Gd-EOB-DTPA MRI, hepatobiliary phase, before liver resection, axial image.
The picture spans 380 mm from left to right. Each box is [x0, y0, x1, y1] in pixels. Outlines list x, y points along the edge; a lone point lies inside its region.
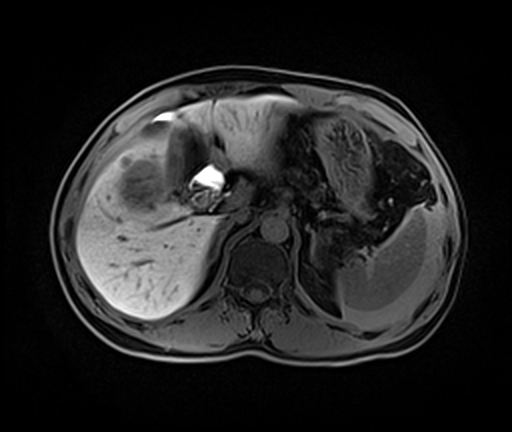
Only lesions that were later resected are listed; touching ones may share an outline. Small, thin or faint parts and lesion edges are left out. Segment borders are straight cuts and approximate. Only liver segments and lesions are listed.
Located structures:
- Segment III: outline 244,96 287,96 301,106 299,113 288,115 281,122 277,132 277,149 261,167 255,169 238,169 226,161 222,136 214,129 212,121 212,106 218,98
- Segment IV: outline 136,140 163,140 164,142 169,142 169,149 167,150 165,159 162,159 159,155 156,155 153,151 150,151 147,147 144,147 139,141 and outline 194,100 207,102 211,106 207,110 211,118 209,129 215,130 211,141 204,135 204,130 197,123 182,121 181,119 162,119 158,121 158,118 164,112 179,110 188,102
- Segment V: outline 134,140 165,160 163,177 171,193 182,206 196,214 225,214 215,231 78,233 78,218 90,184 100,177 100,172 116,154
- Segment VI: outline 150,232 215,233 211,234 209,251 203,266 203,285 197,293 169,315 162,315 157,319 140,319 122,313 110,305 106,296 90,281 80,261 78,234
- Focal liver lesion: [116, 156, 165, 213]; located in segment V; measuring 46 mm on this slice; hypointense relative to the liver